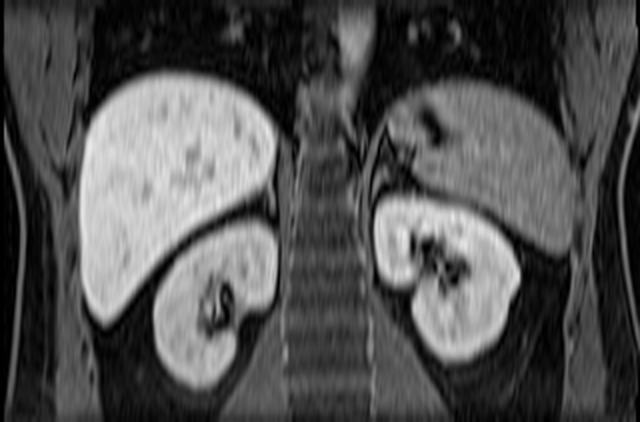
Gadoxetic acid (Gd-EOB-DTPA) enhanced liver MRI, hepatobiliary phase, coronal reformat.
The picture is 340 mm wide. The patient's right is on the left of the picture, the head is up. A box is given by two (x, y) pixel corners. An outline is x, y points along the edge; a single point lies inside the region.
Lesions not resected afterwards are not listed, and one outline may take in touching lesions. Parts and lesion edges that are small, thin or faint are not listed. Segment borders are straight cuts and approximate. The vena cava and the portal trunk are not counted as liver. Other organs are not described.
{"liver": "(80, 73)-(275, 322)", "spleen": "(416, 79)-(571, 256)"}
This slice passes through no resected lesion.